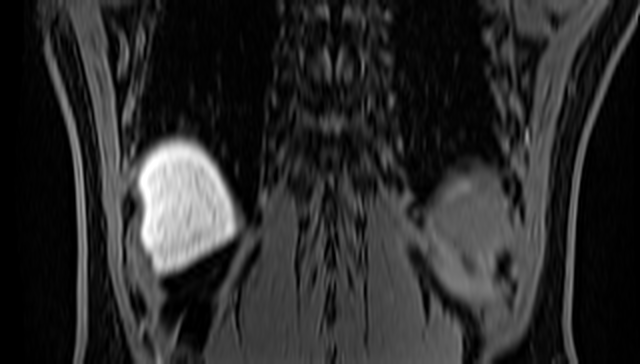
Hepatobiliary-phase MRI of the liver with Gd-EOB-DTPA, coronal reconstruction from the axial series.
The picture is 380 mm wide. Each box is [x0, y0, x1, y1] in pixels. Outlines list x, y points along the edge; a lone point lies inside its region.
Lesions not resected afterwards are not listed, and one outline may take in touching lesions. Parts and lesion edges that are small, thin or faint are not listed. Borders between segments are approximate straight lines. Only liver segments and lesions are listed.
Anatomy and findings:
- Segment 6: [142, 207, 233, 272]
- Segment 7: [140, 142, 229, 206]
This slice passes through no resected lesion.